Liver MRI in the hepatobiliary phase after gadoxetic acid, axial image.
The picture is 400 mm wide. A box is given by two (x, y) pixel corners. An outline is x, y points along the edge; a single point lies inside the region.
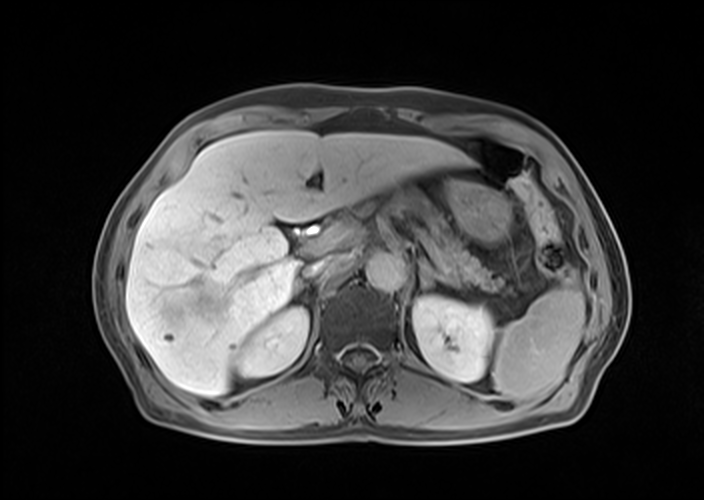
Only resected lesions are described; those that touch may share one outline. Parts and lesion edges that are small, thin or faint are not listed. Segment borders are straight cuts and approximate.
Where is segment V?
Outline (192, 164) (273, 222) (287, 244) (287, 253) (301, 265) (291, 278) (291, 287) (132, 327) (126, 307) (126, 288) (138, 230) (152, 204) (177, 184).
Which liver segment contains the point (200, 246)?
Segment V.
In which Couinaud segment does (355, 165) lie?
Segment III.
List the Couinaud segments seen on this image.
Segments III, IV, V and VI.